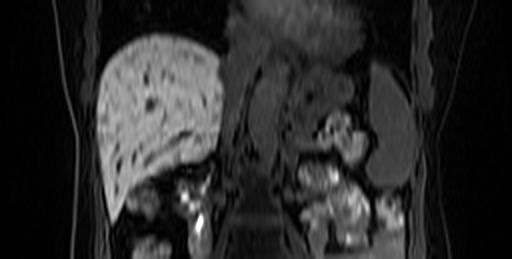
Liver MRI in the hepatobiliary phase after gadoxetic acid, coronal reformatted image.
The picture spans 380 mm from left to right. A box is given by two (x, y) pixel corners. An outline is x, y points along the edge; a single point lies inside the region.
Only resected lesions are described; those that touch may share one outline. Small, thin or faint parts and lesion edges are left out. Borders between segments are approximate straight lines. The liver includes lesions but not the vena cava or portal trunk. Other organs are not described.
Liver: (98, 33)-(223, 220). Spleen: (368, 62)-(413, 184).